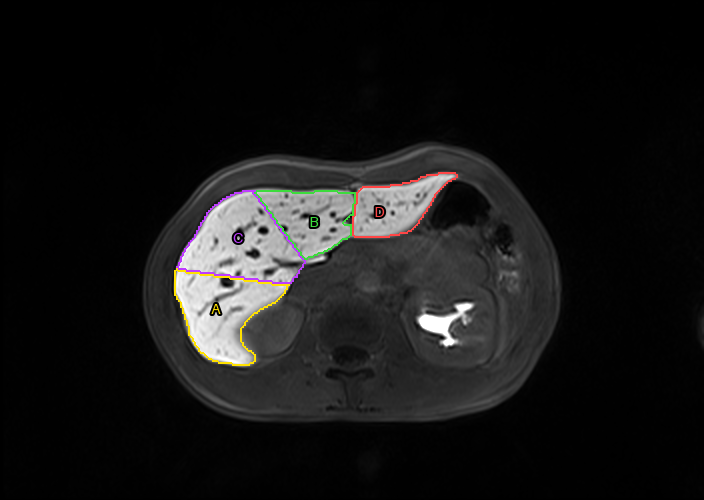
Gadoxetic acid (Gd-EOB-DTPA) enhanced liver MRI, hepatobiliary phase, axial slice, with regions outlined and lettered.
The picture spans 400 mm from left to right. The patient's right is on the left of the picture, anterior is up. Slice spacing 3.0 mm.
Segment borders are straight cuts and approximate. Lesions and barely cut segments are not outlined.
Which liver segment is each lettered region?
A: segment VI
B: segment IV
C: segment V
D: segment III